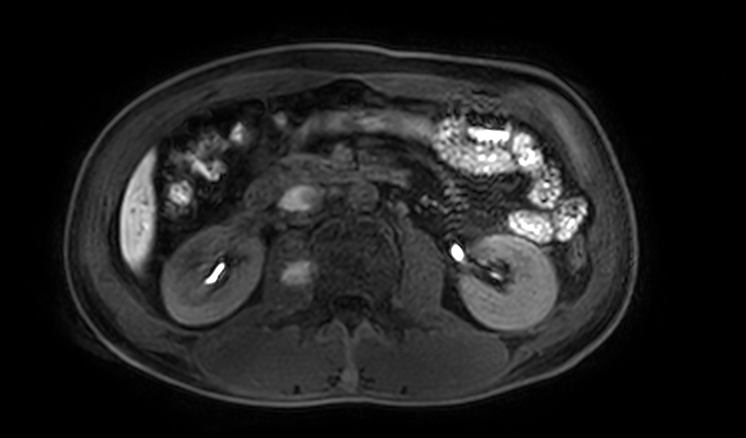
Gadoxetic acid (Gd-EOB-DTPA) enhanced liver MRI, hepatobiliary phase, transverse slice.
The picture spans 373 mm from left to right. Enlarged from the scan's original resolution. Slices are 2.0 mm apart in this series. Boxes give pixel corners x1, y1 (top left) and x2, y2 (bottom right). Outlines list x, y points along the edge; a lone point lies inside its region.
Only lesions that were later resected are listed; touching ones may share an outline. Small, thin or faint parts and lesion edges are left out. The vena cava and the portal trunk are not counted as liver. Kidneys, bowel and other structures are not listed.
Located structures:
- Liver: x1=120 y1=150 x2=157 y2=265
- Right paraspinal muscle group: x1=196 y1=326 x2=341 y2=393
- Left paraspinal muscle group: x1=354 y1=328 x2=507 y2=393
This slice passes through no resected lesion.